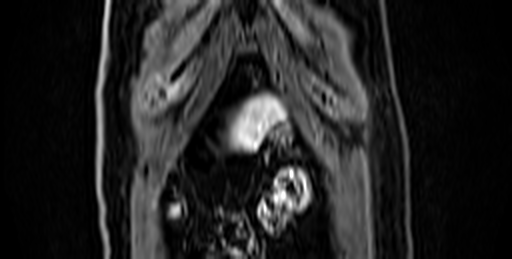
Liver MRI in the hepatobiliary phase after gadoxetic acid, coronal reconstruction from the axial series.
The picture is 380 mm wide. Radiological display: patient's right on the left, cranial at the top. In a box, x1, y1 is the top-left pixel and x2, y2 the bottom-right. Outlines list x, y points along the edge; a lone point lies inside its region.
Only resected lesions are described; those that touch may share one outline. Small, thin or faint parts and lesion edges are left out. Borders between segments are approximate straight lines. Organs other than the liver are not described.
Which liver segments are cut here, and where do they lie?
Segment II: outline 261,93 268,93 274,97 281,108 244,108 251,97 258,97. Segment III: outline 241,109 282,109 283,116 281,120 275,120 269,126 254,149 229,149 224,138 232,118.
No resected lesion lies on this slice.